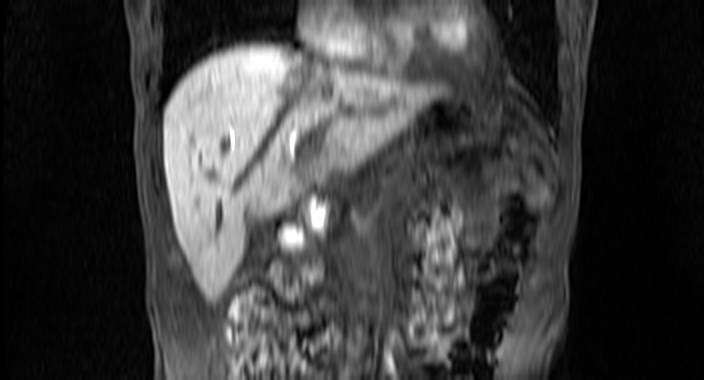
Hepatobiliary-phase MRI of the liver with Gd-EOB-DTPA, coronal reconstruction from the axial series.
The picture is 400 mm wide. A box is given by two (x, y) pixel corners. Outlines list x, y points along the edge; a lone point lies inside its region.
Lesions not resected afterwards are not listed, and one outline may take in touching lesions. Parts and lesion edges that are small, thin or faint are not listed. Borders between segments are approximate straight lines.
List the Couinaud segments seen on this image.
S2, S3, S4, S5 and S8.
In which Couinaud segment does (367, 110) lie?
S2.
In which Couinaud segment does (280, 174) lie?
S4.
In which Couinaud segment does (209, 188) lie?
S5.